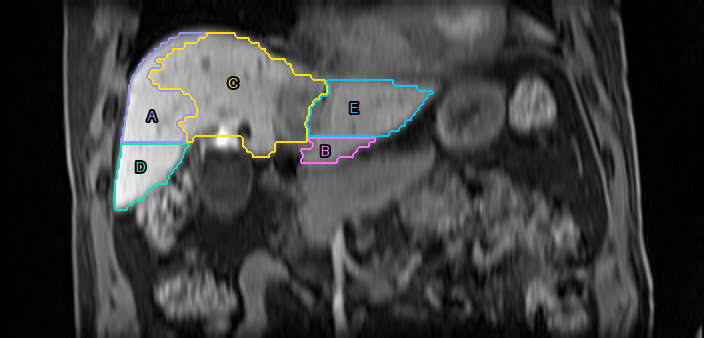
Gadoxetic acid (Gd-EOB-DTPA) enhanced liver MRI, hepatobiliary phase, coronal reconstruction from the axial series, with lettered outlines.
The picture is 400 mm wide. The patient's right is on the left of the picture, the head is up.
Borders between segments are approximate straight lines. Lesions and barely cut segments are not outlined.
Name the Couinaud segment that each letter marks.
A: segment VIII (right anterior section, superior)
B: segment III (left lateral section, inferior)
C: segment IV (left medial section)
D: segment V (right anterior section, inferior)
E: segment II (left lateral section, superior)